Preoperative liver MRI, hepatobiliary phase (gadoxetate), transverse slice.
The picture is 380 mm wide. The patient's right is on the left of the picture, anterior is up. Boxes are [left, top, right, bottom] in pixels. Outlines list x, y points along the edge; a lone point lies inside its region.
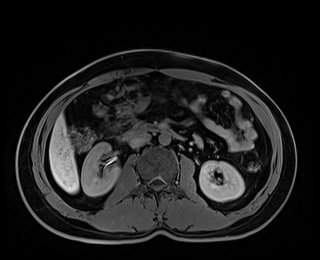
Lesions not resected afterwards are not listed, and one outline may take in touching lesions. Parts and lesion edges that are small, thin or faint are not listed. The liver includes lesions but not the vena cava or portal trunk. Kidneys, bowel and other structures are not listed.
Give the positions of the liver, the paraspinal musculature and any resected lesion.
The liver is seen at outline 60,115 62,115 64,120 65,133 70,145 77,174 78,187 73,192 67,191 57,182 50,164 49,148 51,136 56,120. The right paraspinal musculature is seen at outline 132,199 142,199 144,201 151,200 153,202 153,214 155,217 152,219 154,224 151,227 139,230 135,229 133,231 121,231 103,229 95,226 91,222 92,217 98,213. The left paraspinal musculature is seen at outline 169,196 172,196 177,200 185,198 204,208 220,213 228,219 228,223 220,227 198,230 170,227 166,222 168,219 160,208 161,200.